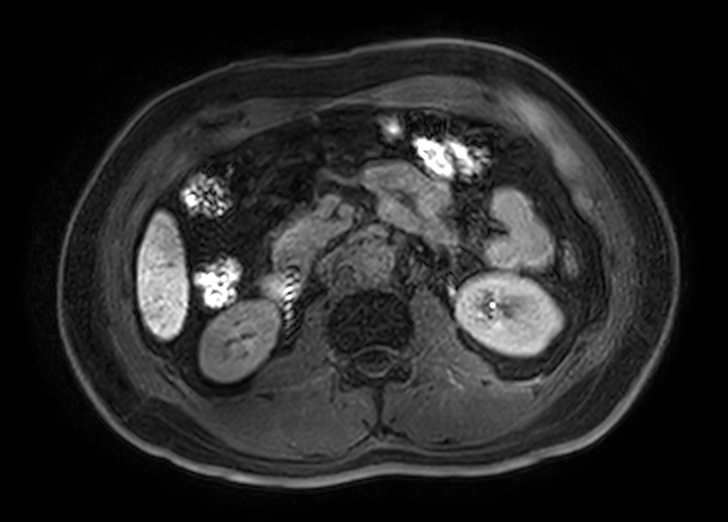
Gd-EOB-DTPA MRI, hepatobiliary phase, before liver resection, axial image.
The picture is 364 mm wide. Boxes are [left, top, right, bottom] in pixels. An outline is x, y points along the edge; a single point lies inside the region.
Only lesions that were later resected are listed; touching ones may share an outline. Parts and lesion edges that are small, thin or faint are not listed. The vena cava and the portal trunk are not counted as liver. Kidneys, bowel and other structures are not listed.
{"liver": "outline 156,214 165,214 173,222 185,268 185,315 181,327 171,337 152,331 138,297 138,256", "right paraspinal muscle group (erector spinae)": "outline 326,374 328,392 361,394 369,406 369,421 363,435 341,453 266,455 240,447 210,423 210,418 224,408 241,406 246,400 283,396", "left paraspinal muscle group (erector spinae)": "outline 424,384 475,384 504,390 527,386 533,392 533,403 521,423 489,439 458,443 446,435 445,441 420,443 388,425 384,404 394,390 411,390"}
No lesion that was later resected is cut by this slice.